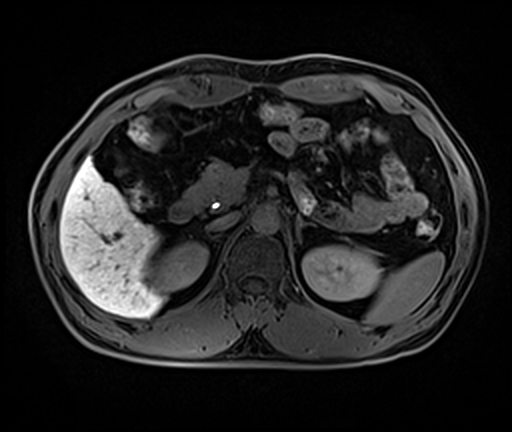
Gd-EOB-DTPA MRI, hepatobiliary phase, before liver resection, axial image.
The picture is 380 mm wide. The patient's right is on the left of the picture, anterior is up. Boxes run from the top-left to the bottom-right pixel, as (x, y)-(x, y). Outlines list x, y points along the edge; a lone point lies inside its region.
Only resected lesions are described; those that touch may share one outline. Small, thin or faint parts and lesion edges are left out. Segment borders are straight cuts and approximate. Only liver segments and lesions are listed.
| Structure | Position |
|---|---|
| segment V | (96, 223) |
| segment VI | (115, 284) |